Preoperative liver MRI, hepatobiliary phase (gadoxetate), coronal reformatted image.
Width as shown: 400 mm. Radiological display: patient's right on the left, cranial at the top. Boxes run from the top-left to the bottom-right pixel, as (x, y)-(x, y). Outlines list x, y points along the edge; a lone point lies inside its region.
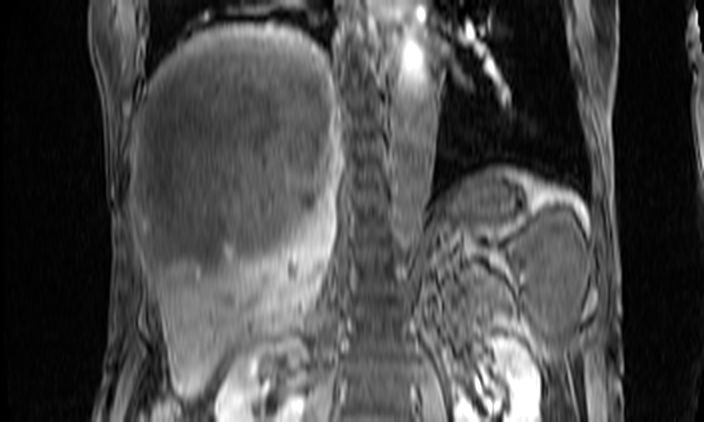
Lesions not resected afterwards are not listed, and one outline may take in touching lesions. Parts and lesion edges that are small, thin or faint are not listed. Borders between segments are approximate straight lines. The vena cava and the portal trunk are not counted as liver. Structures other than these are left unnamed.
The liver is seen at (130, 21)-(343, 400). The spleen occupies (508, 206)-(587, 358). The hepatic lesion occupies (134, 26)-(335, 284), lying in S7 and S8, measuring 161 mm on this slice, darker than the surrounding parenchyma.